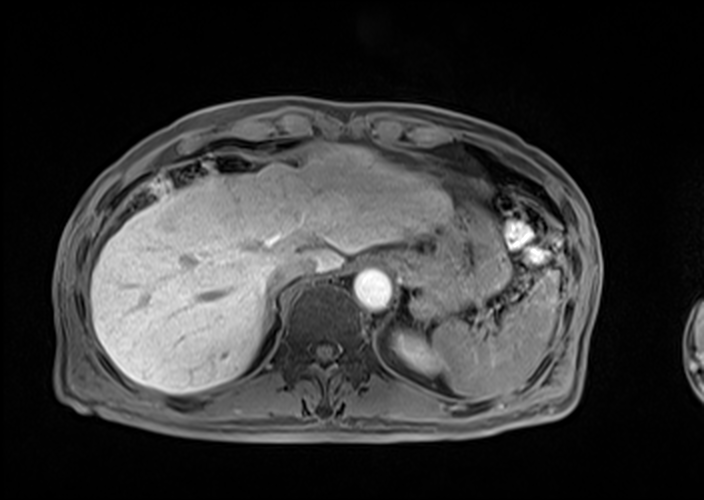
Gadoxetic acid (Gd-EOB-DTPA) enhanced liver MRI, hepatobiliary phase, transverse slice.
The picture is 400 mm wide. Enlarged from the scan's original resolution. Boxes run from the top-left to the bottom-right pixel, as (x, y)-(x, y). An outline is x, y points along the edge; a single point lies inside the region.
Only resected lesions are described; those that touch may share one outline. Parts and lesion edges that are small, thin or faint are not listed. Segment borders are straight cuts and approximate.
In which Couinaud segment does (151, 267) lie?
S8.
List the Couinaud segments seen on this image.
S1, S2, S4, S7 and S8.
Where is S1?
(308, 248)-(343, 271).